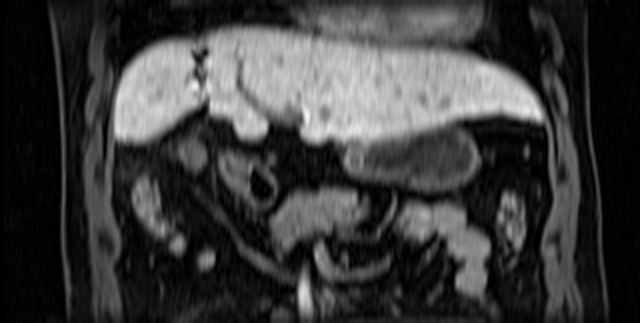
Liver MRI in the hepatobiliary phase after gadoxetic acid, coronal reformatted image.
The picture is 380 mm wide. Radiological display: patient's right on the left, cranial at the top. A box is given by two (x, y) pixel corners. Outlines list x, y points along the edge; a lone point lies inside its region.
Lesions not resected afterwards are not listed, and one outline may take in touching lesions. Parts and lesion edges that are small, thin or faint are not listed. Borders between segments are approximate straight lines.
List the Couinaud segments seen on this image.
Segments II, III, IV, V and VIII.
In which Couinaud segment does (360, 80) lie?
Segment II (left lateral section, superior).